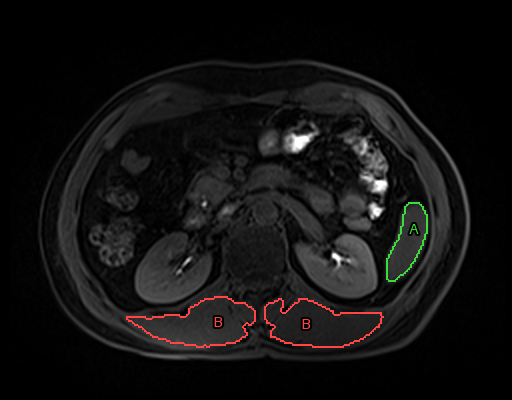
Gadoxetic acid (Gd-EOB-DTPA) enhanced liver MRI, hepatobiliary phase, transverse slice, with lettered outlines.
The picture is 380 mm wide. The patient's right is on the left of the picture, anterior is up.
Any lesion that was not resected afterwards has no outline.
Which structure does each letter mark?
A: spleen
B: paraspinal muscle group (erector spinae)